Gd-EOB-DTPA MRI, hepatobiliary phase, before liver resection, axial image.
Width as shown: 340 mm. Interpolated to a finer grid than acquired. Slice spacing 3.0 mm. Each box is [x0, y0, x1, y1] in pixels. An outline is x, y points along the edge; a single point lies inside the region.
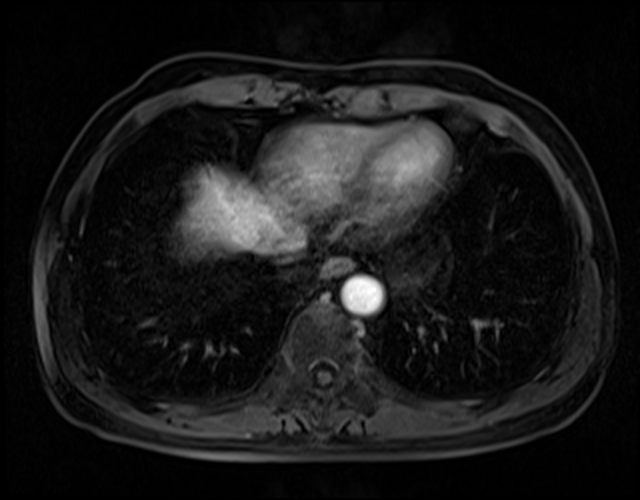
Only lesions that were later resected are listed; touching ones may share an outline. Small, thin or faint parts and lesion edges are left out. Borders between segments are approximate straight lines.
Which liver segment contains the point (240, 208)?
Segment IV.
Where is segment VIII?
Outline 190,204 195,204 237,230 249,238 251,243 247,247 220,247 203,253 184,251 180,239 180,220.
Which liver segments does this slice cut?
Segments IV and VIII.
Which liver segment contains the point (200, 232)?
Segment VIII.
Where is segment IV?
Outline 208,172 221,174 251,190 269,208 271,223 255,239 246,237 194,203 194,186 198,178.